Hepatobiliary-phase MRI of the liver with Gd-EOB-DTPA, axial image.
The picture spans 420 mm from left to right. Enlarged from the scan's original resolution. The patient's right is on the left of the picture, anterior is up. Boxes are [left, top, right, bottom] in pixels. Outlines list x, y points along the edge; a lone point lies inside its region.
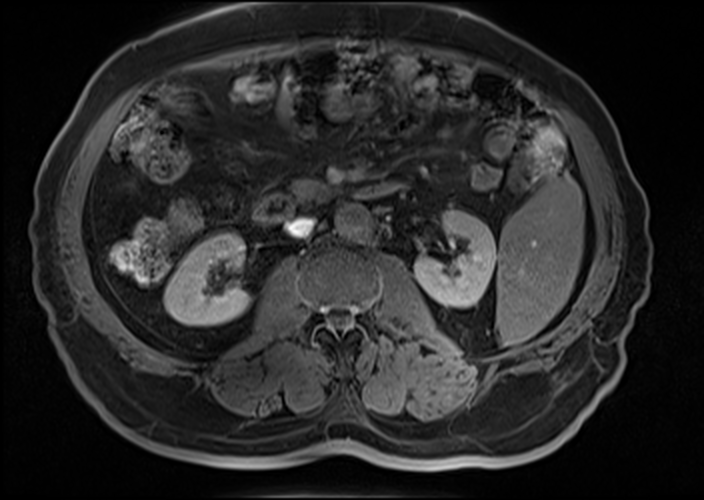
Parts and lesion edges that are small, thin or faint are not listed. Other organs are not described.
The spleen occupies [500, 178, 579, 339]. The right back muscle group (paraspinal) lies at [212, 346, 331, 415]. The left back muscle group (paraspinal) is seen at [356, 336, 477, 419].